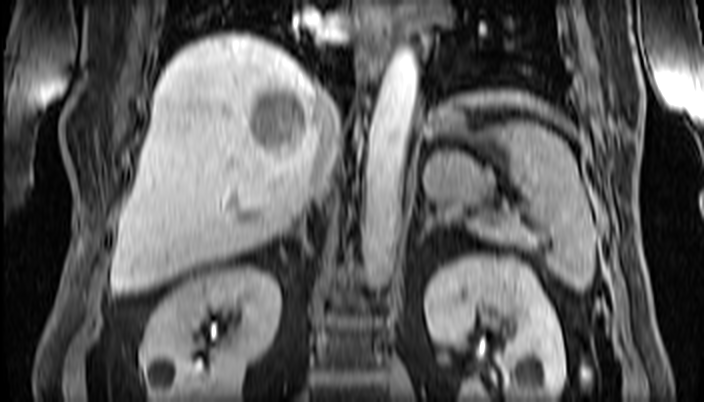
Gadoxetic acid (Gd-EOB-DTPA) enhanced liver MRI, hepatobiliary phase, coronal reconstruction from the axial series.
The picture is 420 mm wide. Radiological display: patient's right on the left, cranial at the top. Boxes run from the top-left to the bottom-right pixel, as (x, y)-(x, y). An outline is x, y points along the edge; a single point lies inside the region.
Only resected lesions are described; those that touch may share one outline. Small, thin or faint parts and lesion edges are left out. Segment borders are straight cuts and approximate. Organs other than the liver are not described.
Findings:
- Segment 2: (477, 100)
- Segment 5: outline (139, 165) (261, 166) (261, 169) (245, 170) (240, 180) (223, 180) (220, 185) (185, 185) (182, 190) (165, 190) (162, 195) (128, 195)
- Segment 6: outline (275, 165) (313, 166) (305, 177) (299, 204) (276, 235) (236, 255) (175, 270) (159, 285) (112, 290) (110, 272) (128, 196) (162, 196) (165, 191) (182, 191) (185, 186) (220, 186) (223, 181) (240, 181) (245, 171)
- Segment 7: outline (209, 40) (254, 40) (289, 61) (319, 101) (314, 165) (276, 164) (280, 157) (270, 154) (270, 142) (280, 126) (272, 116) (280, 116) (281, 110) (208, 104) (239, 100) (234, 81) (242, 79) (202, 54) (184, 54)
- Segment 8: outline (179, 55) (202, 55) (241, 76) (233, 81) (239, 99) (209, 99) (209, 106) (281, 111) (271, 116) (279, 126) (269, 142) (269, 154) (279, 157) (274, 165) (140, 164) (154, 96) (164, 71)
- Focal liver lesion: outline (261, 85) (282, 85) (284, 90) (292, 90) (297, 99) (303, 101) (307, 124) (300, 150) (293, 150) (290, 155) (275, 155) (272, 150) (263, 150) (248, 139) (248, 116); in segment 7, extending into segment 8; measuring 45 mm on this slice; hypointense to the surrounding liver